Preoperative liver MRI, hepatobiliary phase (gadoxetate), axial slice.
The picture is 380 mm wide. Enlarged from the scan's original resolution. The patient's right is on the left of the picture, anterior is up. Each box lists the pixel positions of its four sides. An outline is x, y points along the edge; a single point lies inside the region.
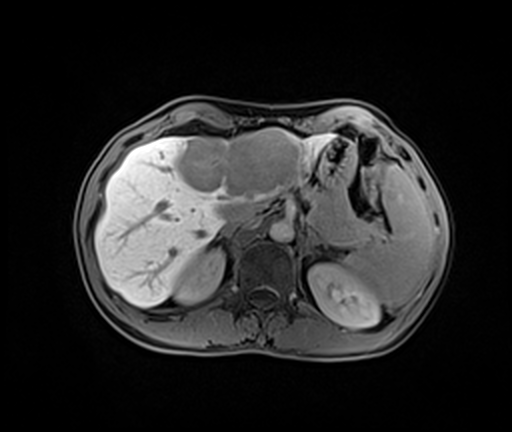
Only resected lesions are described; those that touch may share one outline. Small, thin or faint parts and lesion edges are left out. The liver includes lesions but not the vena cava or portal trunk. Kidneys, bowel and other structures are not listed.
Anatomy and findings:
- Liver: outline (262, 128) (277, 128) (298, 140) (320, 134) (329, 134) (331, 137) (317, 152) (301, 181) (294, 181) (281, 191) (259, 199) (228, 199) (219, 208) (221, 227) (185, 264) (173, 284) (171, 293) (163, 301) (145, 307) (128, 301) (108, 283) (96, 251) (96, 228) (106, 213) (106, 186) (120, 169) (126, 156) (132, 150) (162, 138) (231, 140)
- Spleen: outline (394, 162) (413, 180) (419, 195) (427, 204) (435, 230) (431, 271) (419, 291) (401, 305) (390, 305) (369, 277) (354, 271) (346, 263) (346, 258) (352, 252) (374, 244) (391, 244) (394, 239) (392, 222) (382, 195) (384, 170)
- Right back muscle group (paraspinal): outline (214, 314) (233, 316) (236, 328) (242, 318) (253, 318) (257, 322) (257, 339) (246, 337) (233, 345) (212, 345) (209, 341) (205, 347) (184, 345) (158, 335) (152, 327) (154, 324) (199, 324)
- Left back muscle group (paraspinal): outline (276, 316) (287, 318) (290, 326) (296, 320) (319, 320) (344, 334) (377, 334) (379, 339) (369, 347) (347, 353) (322, 353) (319, 349) (284, 351) (276, 349) (276, 344) (268, 333) (268, 324)
- Focal liver lesion: outline (262, 128) (283, 130) (293, 138) (297, 148) (297, 167) (285, 183) (271, 191) (230, 195) (226, 191) (227, 179) (222, 179) (217, 189) (200, 191) (178, 175) (178, 150) (184, 142) (192, 138) (231, 140); longest diameter 91 mm here; hypointense to the surrounding liver